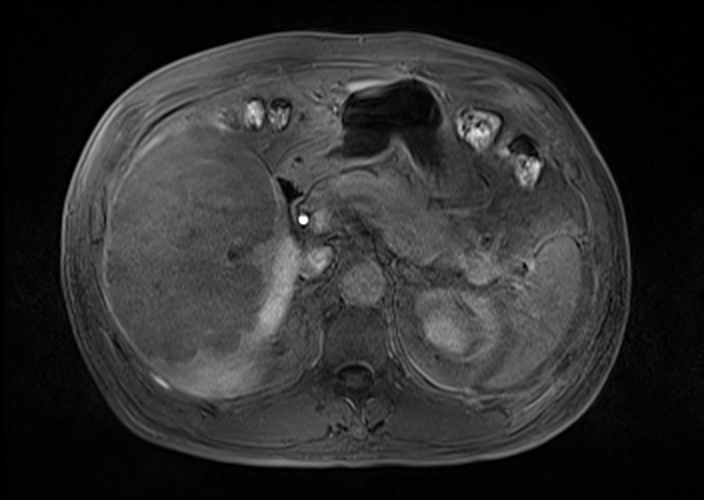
Preoperative liver MRI, hepatobiliary phase (gadoxetate), axial slice.
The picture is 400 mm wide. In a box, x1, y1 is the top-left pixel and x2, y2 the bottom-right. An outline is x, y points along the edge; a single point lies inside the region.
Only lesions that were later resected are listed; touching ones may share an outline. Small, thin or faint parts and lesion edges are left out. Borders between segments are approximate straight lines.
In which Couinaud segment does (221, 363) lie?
Segment 6.
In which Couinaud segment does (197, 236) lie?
Segment 5.
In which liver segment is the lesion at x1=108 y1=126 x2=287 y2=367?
Segment 5.
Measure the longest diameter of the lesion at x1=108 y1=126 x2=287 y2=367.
About 140 mm.
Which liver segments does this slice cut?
Segments 5 and 6.
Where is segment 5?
x1=104 y1=126 x2=299 y2=367.
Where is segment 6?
Outline 292,286 293,303 285,323 257,350 255,369 239,389 223,395 204,395 182,389 152,369.
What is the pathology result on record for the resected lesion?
Hepatocellular carcinoma.